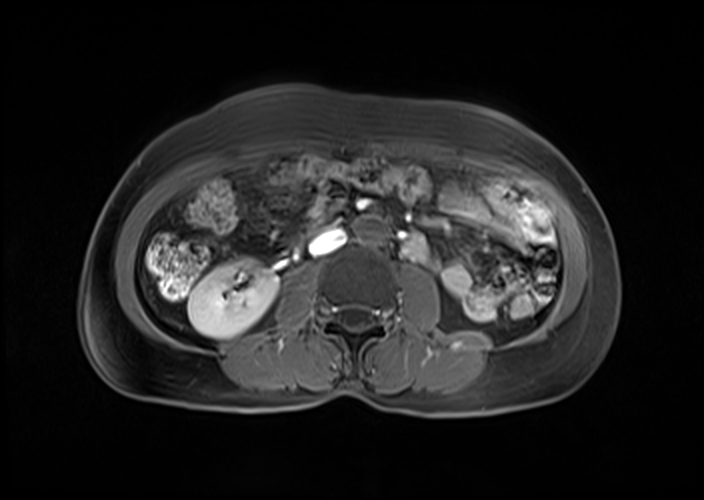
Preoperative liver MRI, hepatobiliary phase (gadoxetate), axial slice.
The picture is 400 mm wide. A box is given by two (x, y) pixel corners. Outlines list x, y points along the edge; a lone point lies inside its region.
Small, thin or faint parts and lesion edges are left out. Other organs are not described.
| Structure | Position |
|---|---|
| right paraspinal muscle group | outline (296, 334) (305, 334) (314, 340) (325, 338) (337, 348) (339, 369) (333, 372) (329, 387) (308, 387) (299, 383) (291, 387) (254, 387) (232, 379) (222, 365) (222, 354) (230, 346) (273, 344) |
| left paraspinal muscle group | outline (400, 336) (432, 348) (461, 346) (477, 350) (485, 358) (485, 367) (477, 379) (472, 379) (463, 389) (449, 393) (409, 385) (396, 389) (395, 393) (382, 393) (366, 373) (366, 352) (380, 340) (393, 342) |